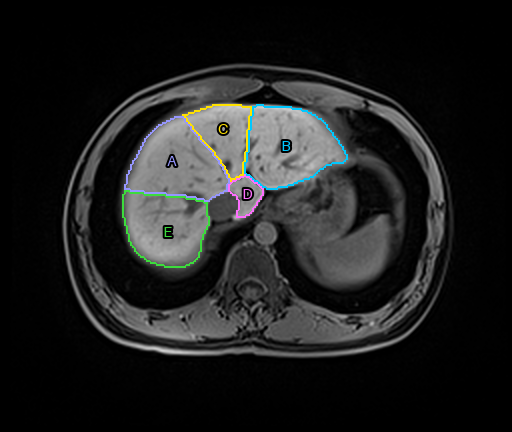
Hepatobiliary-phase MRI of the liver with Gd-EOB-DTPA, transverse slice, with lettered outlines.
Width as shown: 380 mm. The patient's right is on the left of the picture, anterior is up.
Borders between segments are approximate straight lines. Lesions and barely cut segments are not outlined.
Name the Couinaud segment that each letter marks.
A: S8
B: S2
C: S4
D: S1
E: S7